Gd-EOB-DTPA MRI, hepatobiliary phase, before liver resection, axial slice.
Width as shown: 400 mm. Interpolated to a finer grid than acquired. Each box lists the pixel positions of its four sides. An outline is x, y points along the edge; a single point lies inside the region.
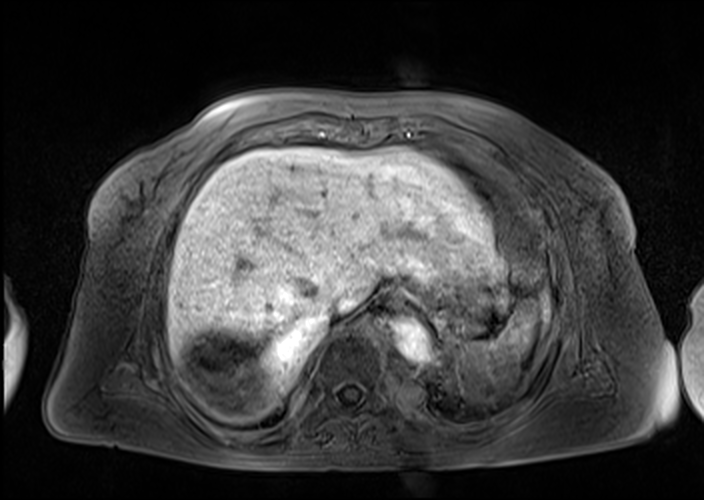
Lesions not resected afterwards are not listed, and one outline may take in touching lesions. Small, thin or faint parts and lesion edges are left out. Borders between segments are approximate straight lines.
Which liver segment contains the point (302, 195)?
Couinaud segment IV.
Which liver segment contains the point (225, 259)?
Couinaud segment VIII.
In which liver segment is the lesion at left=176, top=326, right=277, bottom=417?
Couinaud segment VII.
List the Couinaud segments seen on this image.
Couinaud segments I, II, IV, VII and VIII.